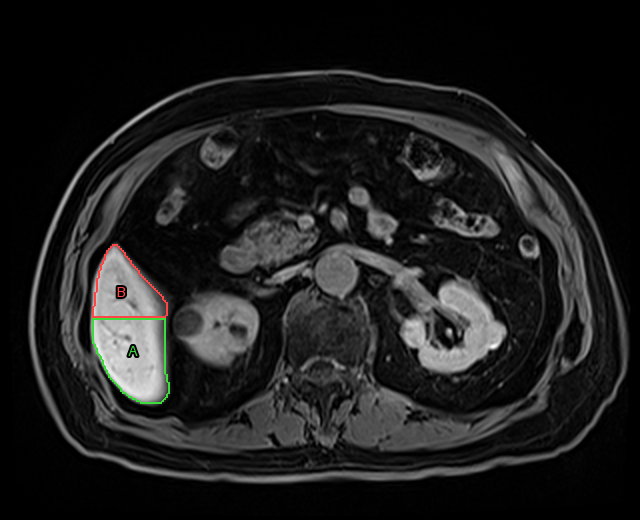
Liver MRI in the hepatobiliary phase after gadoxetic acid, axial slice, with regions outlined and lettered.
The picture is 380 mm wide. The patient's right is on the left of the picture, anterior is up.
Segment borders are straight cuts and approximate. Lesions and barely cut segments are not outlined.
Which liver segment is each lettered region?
A: Couinaud segment VI
B: Couinaud segment V